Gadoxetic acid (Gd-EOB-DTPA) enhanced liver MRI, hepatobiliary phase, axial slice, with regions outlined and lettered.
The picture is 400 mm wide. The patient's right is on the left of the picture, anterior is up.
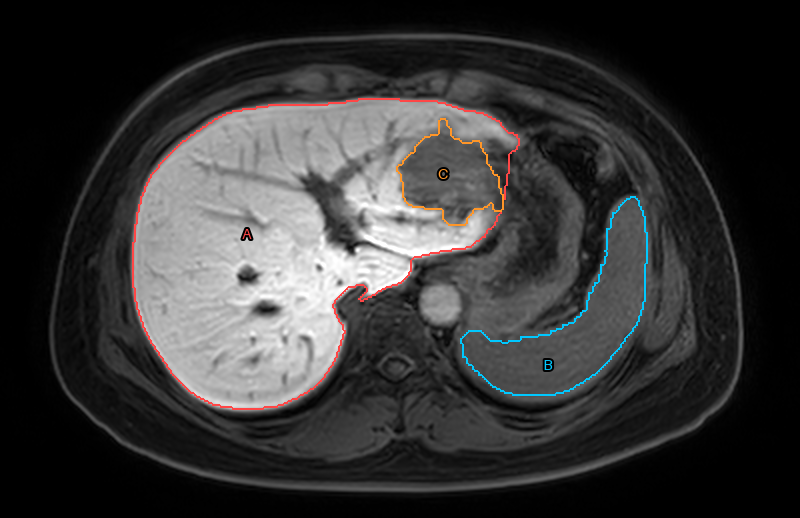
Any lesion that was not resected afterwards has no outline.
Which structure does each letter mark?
A: liver
B: spleen
C: lesion (later resected)